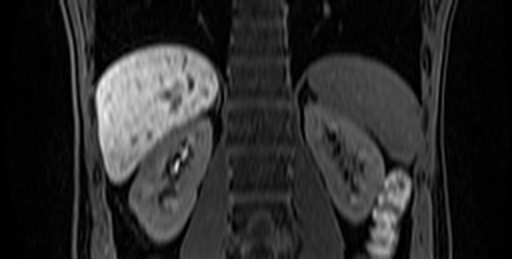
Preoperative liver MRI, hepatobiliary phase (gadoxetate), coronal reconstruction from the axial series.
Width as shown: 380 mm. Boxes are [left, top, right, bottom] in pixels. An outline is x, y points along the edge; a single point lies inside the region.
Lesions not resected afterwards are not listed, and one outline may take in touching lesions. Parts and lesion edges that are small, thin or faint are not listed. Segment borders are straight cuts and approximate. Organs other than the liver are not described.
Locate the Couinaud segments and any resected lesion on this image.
S6 is seen at outline 97,93 215,95 211,104 203,108 197,116 191,116 183,124 175,124 158,141 154,141 151,148 135,163 131,172 122,181 113,181 106,168 100,144. S7 occupies outline 152,45 181,45 183,49 193,49 195,53 205,57 215,74 215,92 98,92 98,86 110,65 114,65 120,57 128,57 136,49 150,49.
This slice passes through no resected lesion.